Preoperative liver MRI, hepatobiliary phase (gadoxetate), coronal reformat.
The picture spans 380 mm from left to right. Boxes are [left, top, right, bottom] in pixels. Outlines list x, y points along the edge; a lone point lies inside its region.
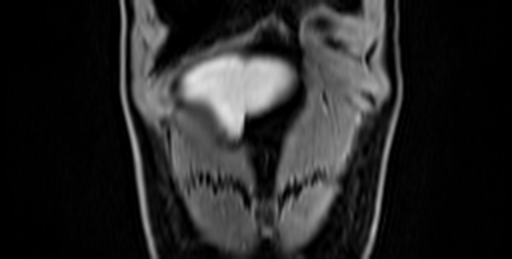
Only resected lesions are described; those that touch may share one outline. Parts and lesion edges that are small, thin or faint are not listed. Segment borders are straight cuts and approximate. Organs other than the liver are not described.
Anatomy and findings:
- Segment II (left lateral section, superior): [252, 57, 289, 72]
- Segment III (left lateral section, inferior): [246, 73, 291, 112]
- Segment IV (left medial section): [184, 57, 251, 133]
No lesion that was later resected is cut by this slice.